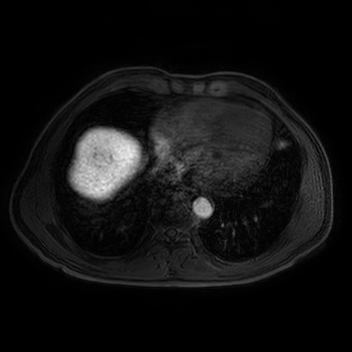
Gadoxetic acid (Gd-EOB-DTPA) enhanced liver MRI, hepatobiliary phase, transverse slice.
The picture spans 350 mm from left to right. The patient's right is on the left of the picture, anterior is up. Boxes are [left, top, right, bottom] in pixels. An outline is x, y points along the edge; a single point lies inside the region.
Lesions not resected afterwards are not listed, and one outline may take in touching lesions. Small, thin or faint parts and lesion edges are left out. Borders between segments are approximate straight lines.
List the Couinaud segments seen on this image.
Couinaud segments IV, VII and VIII.
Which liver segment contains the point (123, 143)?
Couinaud segment IV.
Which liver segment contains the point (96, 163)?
Couinaud segment VIII.